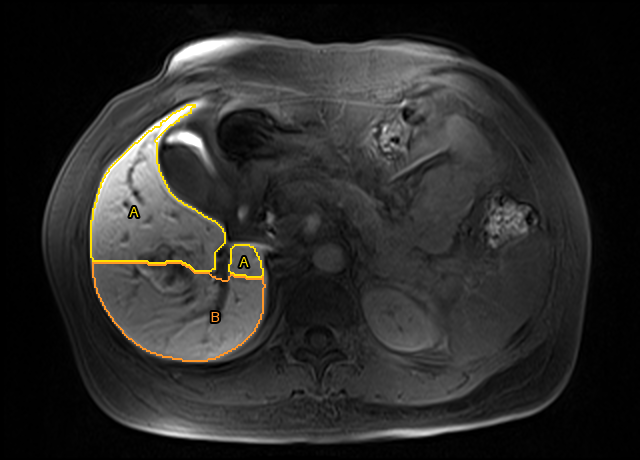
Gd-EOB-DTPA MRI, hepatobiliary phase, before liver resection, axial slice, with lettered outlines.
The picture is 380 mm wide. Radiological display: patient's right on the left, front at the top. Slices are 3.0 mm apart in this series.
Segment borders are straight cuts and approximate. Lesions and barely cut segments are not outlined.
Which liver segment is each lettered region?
A: segment V (right anterior section, inferior)
B: segment VI (right posterior section, inferior)